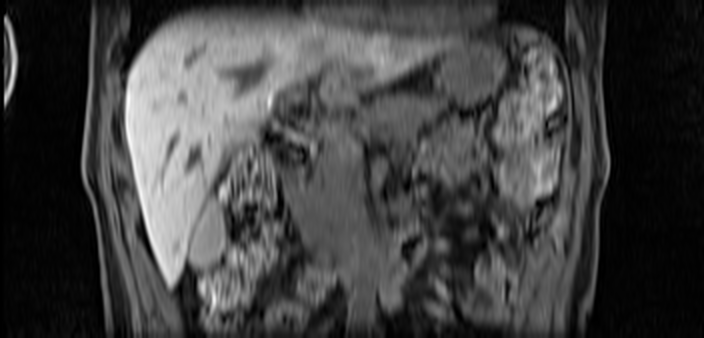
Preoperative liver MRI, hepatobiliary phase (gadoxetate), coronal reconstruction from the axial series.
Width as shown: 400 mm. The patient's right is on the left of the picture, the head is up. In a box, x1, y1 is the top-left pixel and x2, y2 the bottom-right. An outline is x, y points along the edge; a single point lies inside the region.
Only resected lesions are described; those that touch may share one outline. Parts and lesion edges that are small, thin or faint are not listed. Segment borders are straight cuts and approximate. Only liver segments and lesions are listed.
{"segment 1": "(335, 94)", "segment 2": "(361, 62)", "segment 4": "(290, 51)", "segment 5": "(174, 162)", "segment 8": "(198, 68)", "lesion": "x1=308 y1=42 x2=349 y2=52 and x1=308 y1=58 x2=371 y2=105; measuring 37 mm on this slice (largest piece); hypointense relative to the liver"}